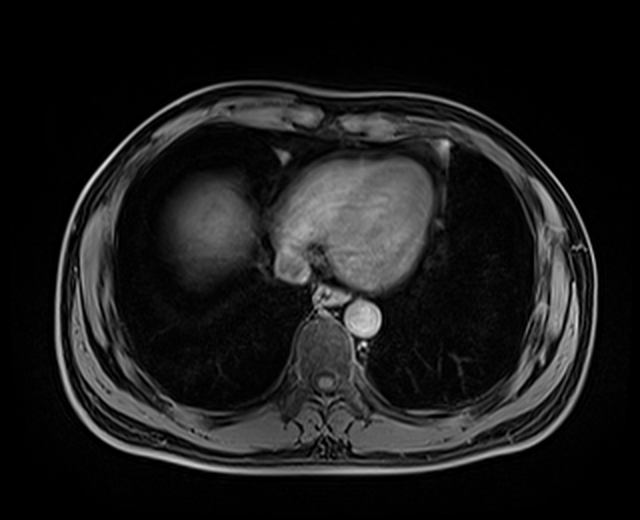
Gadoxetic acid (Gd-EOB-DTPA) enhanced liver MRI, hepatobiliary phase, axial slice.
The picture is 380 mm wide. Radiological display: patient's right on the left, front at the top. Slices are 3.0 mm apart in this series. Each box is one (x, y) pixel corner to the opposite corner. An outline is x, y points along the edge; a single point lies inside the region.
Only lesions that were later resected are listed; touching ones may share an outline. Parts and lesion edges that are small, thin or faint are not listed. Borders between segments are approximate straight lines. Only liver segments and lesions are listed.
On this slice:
- S4: outline 214,184 227,188 237,198 245,216 243,229 232,231 194,203 194,196 200,190
- S8: outline 188,204 199,206 233,232 235,245 231,253 207,263 196,263 188,255 178,227 180,212
This slice passes through no resected lesion.